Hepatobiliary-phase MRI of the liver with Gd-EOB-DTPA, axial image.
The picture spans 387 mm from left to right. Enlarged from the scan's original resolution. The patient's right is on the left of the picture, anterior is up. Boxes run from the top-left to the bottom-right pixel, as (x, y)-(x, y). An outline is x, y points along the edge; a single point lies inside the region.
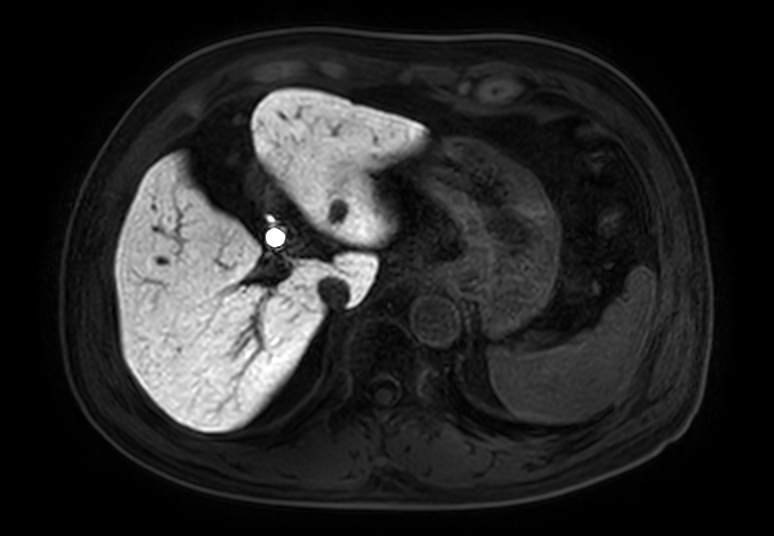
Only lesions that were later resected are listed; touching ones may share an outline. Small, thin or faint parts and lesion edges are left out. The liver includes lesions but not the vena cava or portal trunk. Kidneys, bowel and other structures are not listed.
Liver: outline (180, 152) (187, 152) (195, 189) (257, 240) (259, 257) (247, 281) (264, 292) (275, 292) (306, 262) (335, 262) (346, 254) (377, 260) (377, 277) (357, 301) (348, 299) (341, 277) (317, 282) (323, 311) (305, 349) (247, 417) (225, 429) (202, 429) (164, 411) (130, 373) (120, 331) (118, 248) (128, 214) (148, 174) and box (250, 88)-(423, 243). Spleen: outline (638, 268) (645, 268) (653, 280) (651, 317) (635, 363) (611, 399) (575, 419) (522, 417) (502, 405) (490, 383) (490, 348) (541, 354) (571, 346) (578, 336) (600, 327) (608, 306) (624, 293) (626, 280).
No resected lesion lies on this slice.